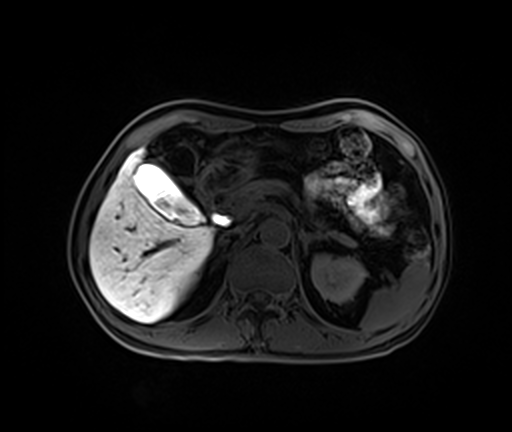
Gadoxetic acid (Gd-EOB-DTPA) enhanced liver MRI, hepatobiliary phase, transverse slice.
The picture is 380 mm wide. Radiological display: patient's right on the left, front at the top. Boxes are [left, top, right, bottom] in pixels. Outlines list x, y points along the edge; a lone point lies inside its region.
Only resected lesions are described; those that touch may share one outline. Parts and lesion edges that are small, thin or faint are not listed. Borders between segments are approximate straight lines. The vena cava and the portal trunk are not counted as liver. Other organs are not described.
{"liver": "outline 134,152 141,152 141,155 131,170 131,183 143,201 170,224 182,228 201,226 211,230 211,247 197,268 191,285 183,292 173,309 155,321 138,321 114,307 100,291 90,265 90,236 98,210 106,199 108,190 116,181 118,172", "spleen": "outline 418,258 429,264 429,277 425,293 417,305 389,327 373,331 360,329 358,326 374,296 382,290 397,290 402,285 400,280 404,270"}
No lesion that was later resected is cut by this slice.